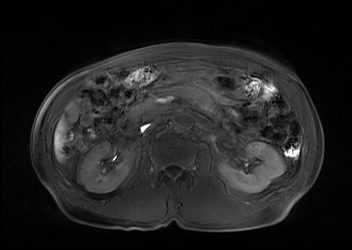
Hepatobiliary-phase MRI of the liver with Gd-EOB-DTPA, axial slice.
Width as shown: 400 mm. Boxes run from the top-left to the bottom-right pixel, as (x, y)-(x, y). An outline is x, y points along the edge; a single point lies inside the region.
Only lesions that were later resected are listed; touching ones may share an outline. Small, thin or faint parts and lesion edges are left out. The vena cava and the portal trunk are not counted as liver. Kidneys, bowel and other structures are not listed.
{"liver": "(54, 117)-(64, 160)", "right back muscle group (paraspinal)": "(105, 184)-(169, 220)", "left back muscle group (paraspinal)": "(178, 184)-(246, 221)"}
This slice passes through no resected lesion.